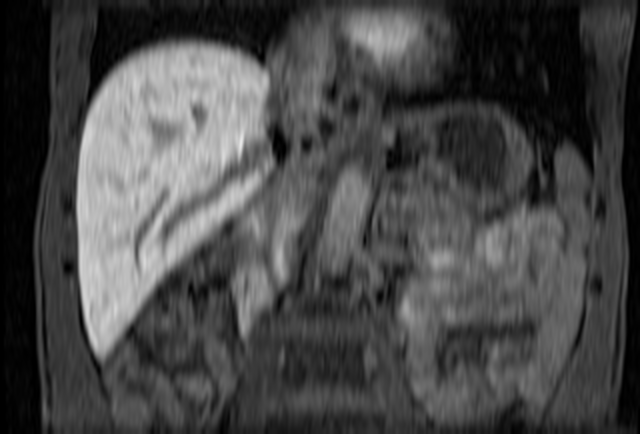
Hepatobiliary-phase MRI of the liver with Gd-EOB-DTPA, coronal reconstruction from the axial series.
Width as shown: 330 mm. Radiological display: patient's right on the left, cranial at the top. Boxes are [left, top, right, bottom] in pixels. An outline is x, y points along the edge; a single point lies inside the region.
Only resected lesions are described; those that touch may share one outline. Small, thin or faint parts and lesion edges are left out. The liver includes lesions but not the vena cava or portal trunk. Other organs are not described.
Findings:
- Liver: outline 151,41 222,41 225,47 242,47 261,68 269,69 273,86 267,161 259,164 259,188 245,198 243,208 219,223 208,243 191,250 151,286 137,317 111,347 111,357 99,365 82,317 78,276 74,205 84,110 108,69 123,54 134,54
- Spleen: outline 565,142 571,149 577,150 579,161 583,164 581,188 585,191 584,196 558,195 559,190 574,188 572,182 558,181 556,150 562,149
No lesion that was later resected is cut by this slice.